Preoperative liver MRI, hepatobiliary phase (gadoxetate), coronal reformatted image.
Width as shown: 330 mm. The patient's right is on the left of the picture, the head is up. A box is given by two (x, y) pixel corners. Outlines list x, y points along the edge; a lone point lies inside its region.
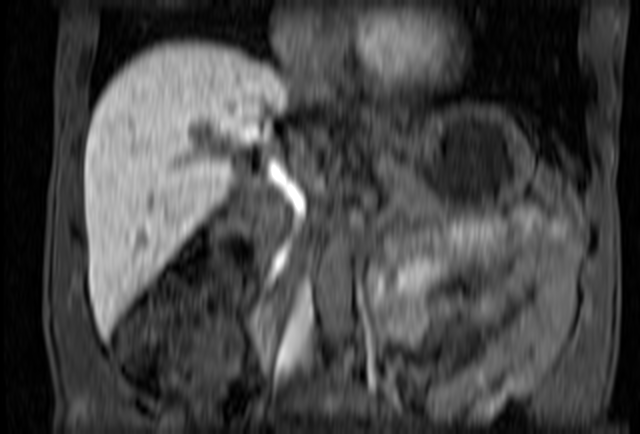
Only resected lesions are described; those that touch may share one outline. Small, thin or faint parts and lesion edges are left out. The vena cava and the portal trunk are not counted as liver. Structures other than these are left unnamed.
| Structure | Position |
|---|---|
| liver | (82, 41)-(291, 345) |
This slice passes through no resected lesion.